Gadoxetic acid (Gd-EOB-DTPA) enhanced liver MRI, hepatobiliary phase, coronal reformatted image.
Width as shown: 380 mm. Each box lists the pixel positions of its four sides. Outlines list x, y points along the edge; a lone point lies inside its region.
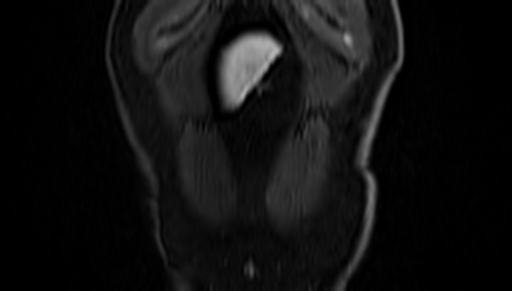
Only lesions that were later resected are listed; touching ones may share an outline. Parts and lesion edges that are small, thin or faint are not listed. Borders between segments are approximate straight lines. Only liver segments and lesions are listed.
Segment II is seen at left=222, top=36, right=281, bottom=68. Segment III occupies left=220, top=69, right=267, bottom=108.